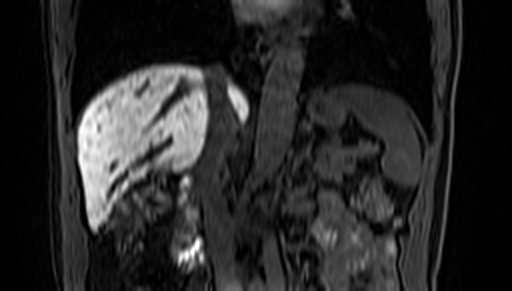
Liver MRI in the hepatobiliary phase after gadoxetic acid, coronal reconstruction from the axial series.
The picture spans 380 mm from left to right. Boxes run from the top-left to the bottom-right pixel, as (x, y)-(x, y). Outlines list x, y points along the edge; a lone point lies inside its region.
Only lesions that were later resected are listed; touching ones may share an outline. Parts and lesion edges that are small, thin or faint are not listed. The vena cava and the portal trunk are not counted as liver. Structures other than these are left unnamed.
The liver occupies outline (152, 65) (187, 65) (189, 69) (197, 69) (207, 98) (203, 144) (195, 160) (184, 169) (146, 169) (142, 177) (129, 181) (109, 203) (105, 217) (94, 229) (88, 221) (86, 191) (78, 160) (78, 130) (82, 118) (90, 102) (109, 85) (120, 81) (122, 77) (128, 77) (130, 73) (138, 73) (140, 69) (150, 69) and outline (233, 85) (243, 94) (247, 102) (247, 116) (245, 120) (242, 120) (242, 118) (238, 116) (230, 99) (230, 90). The spleen is seen at outline (331, 89) (378, 89) (387, 97) (394, 97) (403, 106) (417, 138) (419, 154) (419, 172) (417, 180) (412, 185) (399, 185) (384, 172) (382, 166) (388, 152) (386, 138) (380, 136) (366, 120) (360, 120) (344, 96) (329, 96).
No lesion that was later resected is cut by this slice.